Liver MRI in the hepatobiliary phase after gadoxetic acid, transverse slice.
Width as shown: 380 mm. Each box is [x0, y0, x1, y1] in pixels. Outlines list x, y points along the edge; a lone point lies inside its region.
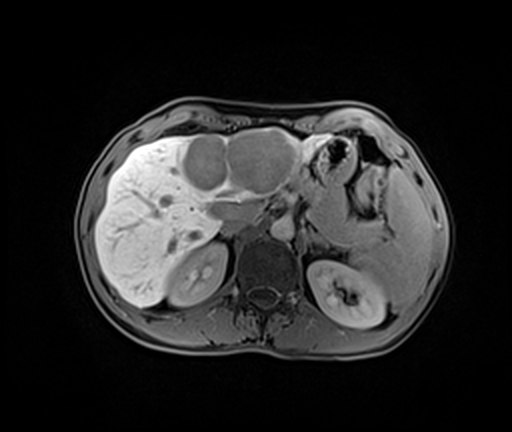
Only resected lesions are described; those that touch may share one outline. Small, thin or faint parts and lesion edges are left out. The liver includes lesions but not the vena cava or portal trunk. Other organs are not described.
The liver lies at outline 256,130 279,130 300,144 320,134 327,139 309,159 300,157 293,177 273,191 241,199 220,193 207,206 207,213 219,222 217,231 175,264 161,299 151,305 128,301 106,277 96,249 96,224 106,207 110,178 136,148 158,140 192,134 237,136. The spleen occupies outline 392,164 397,164 411,182 433,226 433,249 425,281 399,311 392,309 392,300 386,284 371,269 356,267 350,261 356,252 383,246 388,240 396,237 388,217 386,187 386,172. The right paraspinal muscle group (erector spinae) lies at [156, 312, 259, 345]. Left paraspinal muscle group (erector spinae): [268, 312, 379, 351]. The focal liver lesion is seen at [182, 130, 295, 193], longest diameter 86 mm here, hypointense to the surrounding liver.